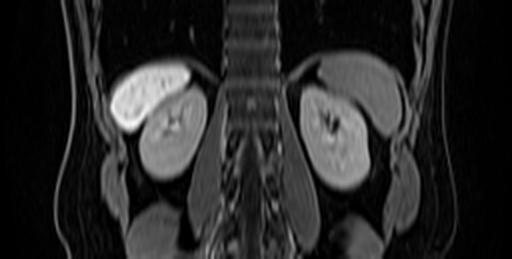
Liver MRI in the hepatobiliary phase after gadoxetic acid, coronal reformat.
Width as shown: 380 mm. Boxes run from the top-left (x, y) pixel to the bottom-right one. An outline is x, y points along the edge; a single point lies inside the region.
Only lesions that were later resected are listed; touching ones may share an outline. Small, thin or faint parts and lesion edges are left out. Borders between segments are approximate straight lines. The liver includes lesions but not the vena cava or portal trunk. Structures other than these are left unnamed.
{"liver": "outline 160,61 175,61 177,65 183,65 187,69 189,75 183,87 165,96 151,112 145,114 135,128 124,128 122,124 118,124 112,112 112,98 118,86 134,69 140,69 142,65 158,65", "spleen": "outline 332,53 367,53 381,61 395,78 401,108 390,137 380,132 372,114 360,100 337,96 332,88 322,83 318,69 322,57 330,57"}
This slice passes through no resected lesion.